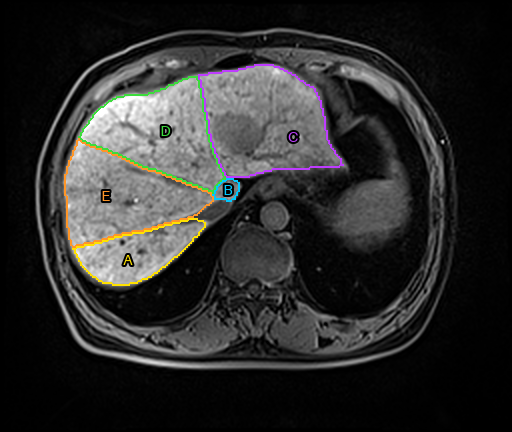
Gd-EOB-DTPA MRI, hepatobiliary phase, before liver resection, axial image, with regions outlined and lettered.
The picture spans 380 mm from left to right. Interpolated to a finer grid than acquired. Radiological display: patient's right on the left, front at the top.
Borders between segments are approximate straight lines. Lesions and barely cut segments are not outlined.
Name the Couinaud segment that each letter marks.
A: segment VII
B: segment I
C: segment II
D: segment IV
E: segment VIII